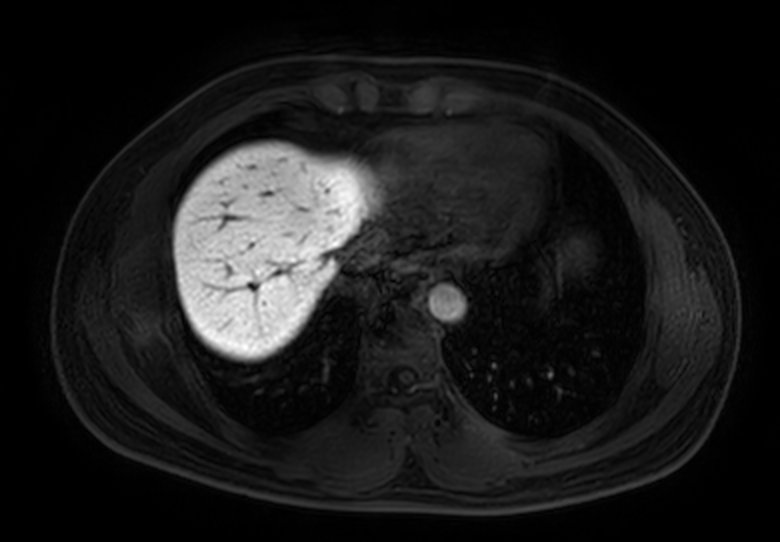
Gadoxetic acid (Gd-EOB-DTPA) enhanced liver MRI, hepatobiliary phase, transverse slice.
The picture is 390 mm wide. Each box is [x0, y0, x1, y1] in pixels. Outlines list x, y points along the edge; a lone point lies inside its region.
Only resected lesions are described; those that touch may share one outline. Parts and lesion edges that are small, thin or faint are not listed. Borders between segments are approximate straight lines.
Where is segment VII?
Outline 332,256 337,262 335,275 273,349 251,355 212,351 196,339 184,317 176,288 289,268.
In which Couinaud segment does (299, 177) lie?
Segment IV.
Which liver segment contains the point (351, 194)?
Segment II.
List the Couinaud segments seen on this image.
Segments II, IV, VII and VIII.
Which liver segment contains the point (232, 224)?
Segment VIII.